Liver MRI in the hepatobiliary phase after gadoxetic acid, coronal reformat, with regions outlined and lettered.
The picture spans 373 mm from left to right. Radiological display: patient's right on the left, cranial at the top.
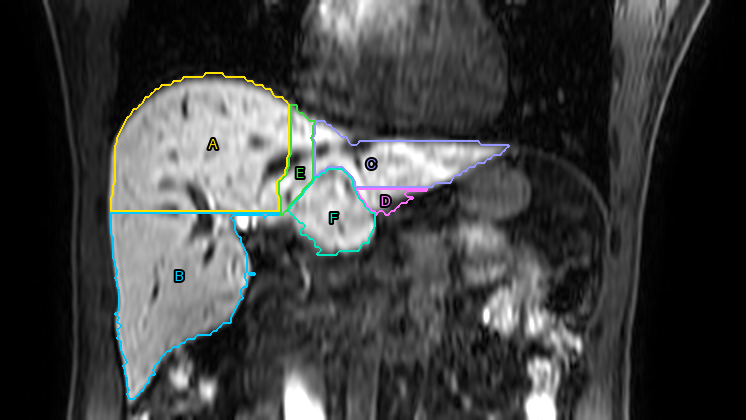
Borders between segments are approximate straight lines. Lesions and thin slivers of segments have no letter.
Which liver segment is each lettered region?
A: Couinaud segment VIII
B: Couinaud segment V
C: Couinaud segment II
D: Couinaud segment III
E: Couinaud segment IV
F: Couinaud segment I